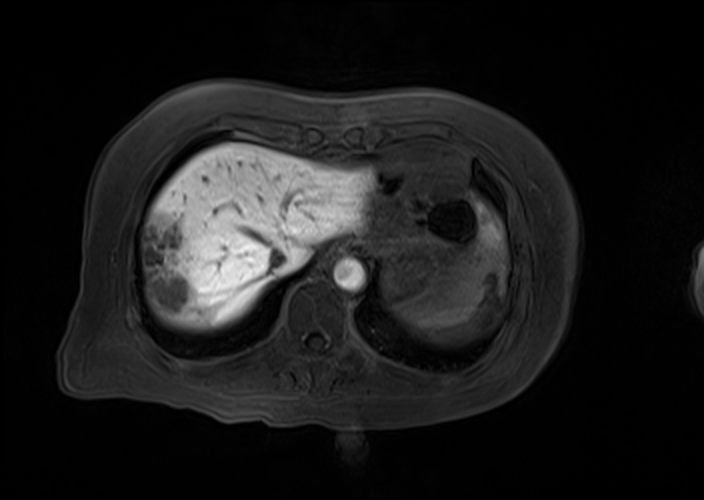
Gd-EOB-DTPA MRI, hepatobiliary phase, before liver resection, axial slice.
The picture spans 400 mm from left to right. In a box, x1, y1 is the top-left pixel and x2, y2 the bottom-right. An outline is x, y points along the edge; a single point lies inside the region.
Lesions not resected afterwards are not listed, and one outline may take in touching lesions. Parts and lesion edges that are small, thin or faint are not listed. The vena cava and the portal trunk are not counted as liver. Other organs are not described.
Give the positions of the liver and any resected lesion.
The liver lies at x1=142 y1=144 x2=369 y2=331. The hepatic lesion lies at x1=144 y1=214 x2=193 y2=313, measuring 57 mm on this slice, darker than the surrounding parenchyma.